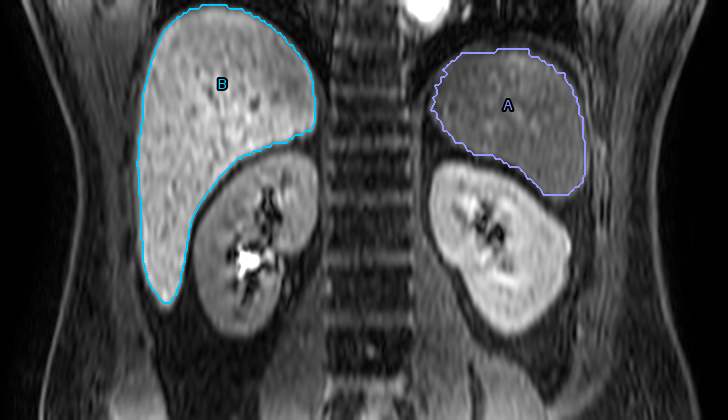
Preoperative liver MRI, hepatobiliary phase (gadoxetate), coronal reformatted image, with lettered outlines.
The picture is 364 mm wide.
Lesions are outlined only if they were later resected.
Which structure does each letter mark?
A: spleen
B: liver